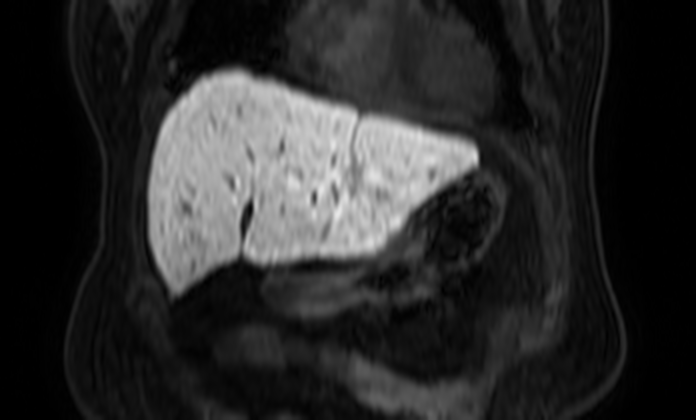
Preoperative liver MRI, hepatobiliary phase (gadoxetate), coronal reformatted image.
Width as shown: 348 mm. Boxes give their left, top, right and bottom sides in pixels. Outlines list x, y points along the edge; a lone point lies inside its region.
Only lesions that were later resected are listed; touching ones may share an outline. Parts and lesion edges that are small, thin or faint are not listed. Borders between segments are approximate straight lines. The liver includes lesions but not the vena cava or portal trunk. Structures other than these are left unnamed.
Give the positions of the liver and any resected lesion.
The liver is seen at left=146, top=72, right=477, bottom=295.
No lesion that was later resected is cut by this slice.